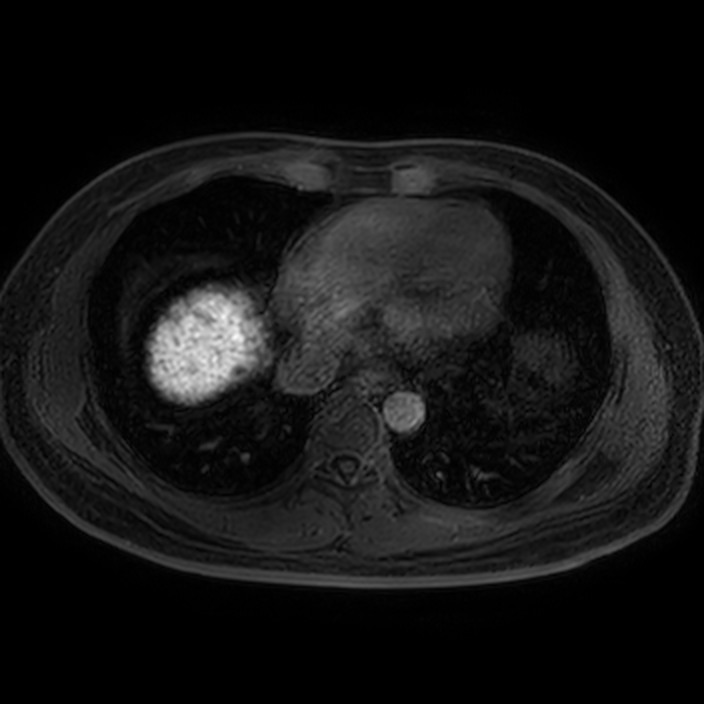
Preoperative liver MRI, hepatobiliary phase (gadoxetate), axial slice.
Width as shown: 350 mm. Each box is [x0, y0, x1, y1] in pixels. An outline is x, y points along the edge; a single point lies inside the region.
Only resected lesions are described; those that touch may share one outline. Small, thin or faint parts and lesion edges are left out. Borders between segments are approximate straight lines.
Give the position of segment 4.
Outline 204,292 233,292 253,306 259,330 255,361 164,323 164,316 174,306.
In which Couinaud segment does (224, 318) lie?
Segment 4.
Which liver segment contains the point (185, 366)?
Segment 8.
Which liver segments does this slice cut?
Segments 4 and 8.
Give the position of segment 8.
Outline 162,322 255,363 203,397 184,399 170,395 158,387 152,375 150,348.